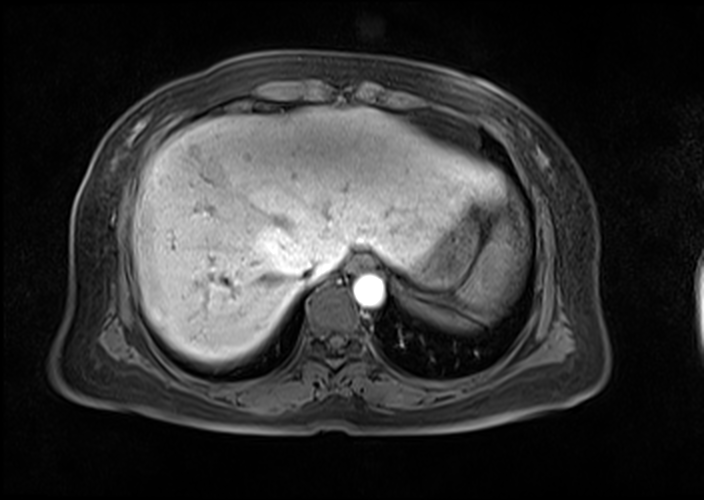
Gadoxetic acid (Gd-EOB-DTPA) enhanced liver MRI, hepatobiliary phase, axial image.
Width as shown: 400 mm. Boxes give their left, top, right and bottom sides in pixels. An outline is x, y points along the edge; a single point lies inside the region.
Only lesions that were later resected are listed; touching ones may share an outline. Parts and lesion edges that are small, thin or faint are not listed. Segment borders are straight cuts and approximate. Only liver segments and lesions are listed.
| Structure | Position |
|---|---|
| segment I | outline (326, 244) (347, 244) (347, 257) (337, 269) (332, 269) (325, 279) (316, 283) (312, 281) (312, 268) (316, 267) (314, 256) (323, 250) |
| segment II | outline (340, 110) (385, 114) (444, 152) (471, 156) (489, 164) (501, 178) (503, 199) (474, 203) (457, 229) (439, 244) (433, 257) (414, 265) (409, 271) (386, 261) (367, 243) (328, 243) |
| segment IV | outline (324, 110) (339, 110) (339, 125) (327, 243) (312, 255) (206, 124) (215, 122) (216, 118) (236, 116) (289, 122) (302, 114) |
| segment VII | outline (282, 276) (301, 276) (301, 289) (281, 312) (269, 335) (241, 355) (188, 355) (166, 343) (146, 315) (142, 290) |
| segment VIII | outline (196, 124) (205, 124) (211, 130) (309, 250) (313, 259) (297, 273) (142, 289) (138, 262) (134, 259) (134, 208) (140, 197) (140, 174) (152, 154) (174, 134) |
| liver lesion | outline (192, 144) (197, 144) (199, 146) (199, 151) (197, 153) (192, 153) (190, 151) (190, 146); lying in segment VIII; measuring 6 mm on this slice |